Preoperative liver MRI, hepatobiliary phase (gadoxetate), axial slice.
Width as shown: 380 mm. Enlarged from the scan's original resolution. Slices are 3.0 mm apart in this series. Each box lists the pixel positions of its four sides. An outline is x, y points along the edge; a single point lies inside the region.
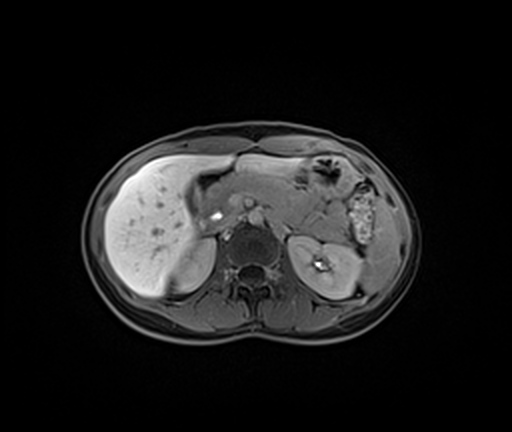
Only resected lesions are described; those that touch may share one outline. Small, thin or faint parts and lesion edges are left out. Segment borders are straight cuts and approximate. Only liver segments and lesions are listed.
{"segment III (left lateral section, inferior)": "(259, 163)", "segment IV (left medial section)": "(194, 164)", "segment V (right anterior section, inferior)": "(153, 199)", "segment VI (right posterior section, inferior)": "(144, 259)"}
No lesion that was later resected is cut by this slice.